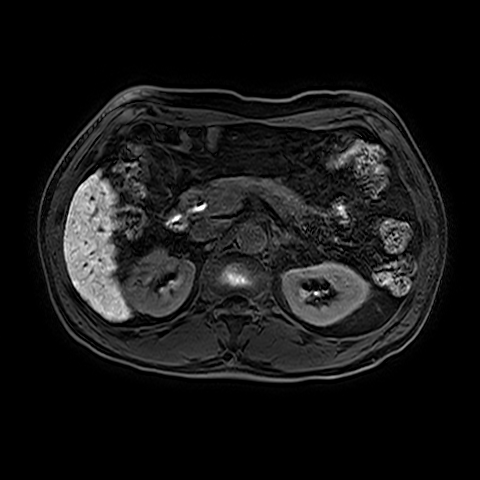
Preoperative liver MRI, hepatobiliary phase (gadoxetate), transverse slice.
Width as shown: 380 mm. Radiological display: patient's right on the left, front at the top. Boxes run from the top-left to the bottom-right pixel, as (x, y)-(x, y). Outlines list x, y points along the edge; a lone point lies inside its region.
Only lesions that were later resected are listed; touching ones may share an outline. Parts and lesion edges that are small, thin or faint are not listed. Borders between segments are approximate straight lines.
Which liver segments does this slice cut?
Segments V and VI.
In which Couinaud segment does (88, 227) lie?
Segment V.